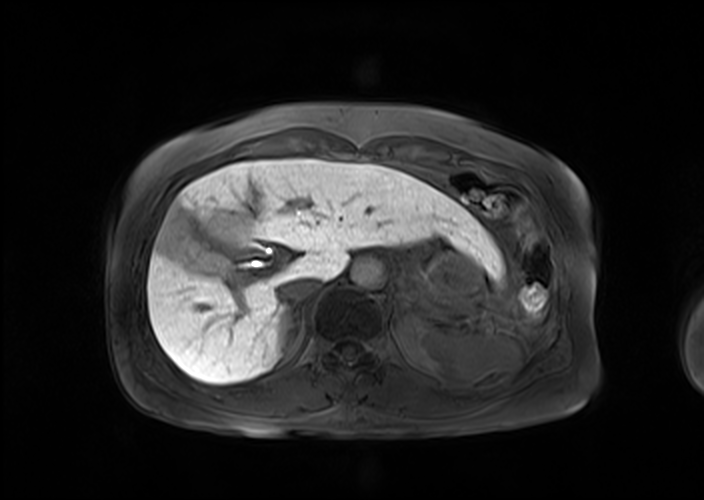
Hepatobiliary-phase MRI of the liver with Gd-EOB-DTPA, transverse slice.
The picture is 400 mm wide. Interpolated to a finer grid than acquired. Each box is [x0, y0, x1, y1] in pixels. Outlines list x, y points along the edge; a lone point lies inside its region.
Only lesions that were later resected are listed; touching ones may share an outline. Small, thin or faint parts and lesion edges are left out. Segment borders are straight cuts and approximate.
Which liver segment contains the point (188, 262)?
Segment V (right anterior section, inferior).
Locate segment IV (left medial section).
Outline 236,164 249,166 251,183 245,205 257,222 259,237 242,241 170,211 186,186.
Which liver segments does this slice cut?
Segments I, III, IV, V and VI.